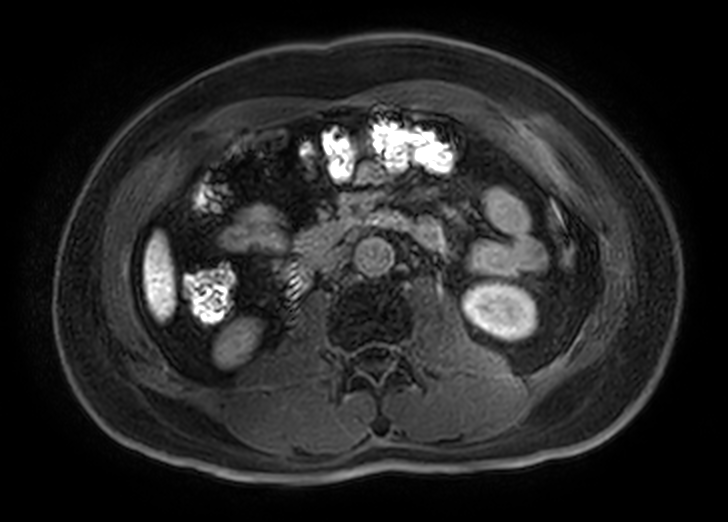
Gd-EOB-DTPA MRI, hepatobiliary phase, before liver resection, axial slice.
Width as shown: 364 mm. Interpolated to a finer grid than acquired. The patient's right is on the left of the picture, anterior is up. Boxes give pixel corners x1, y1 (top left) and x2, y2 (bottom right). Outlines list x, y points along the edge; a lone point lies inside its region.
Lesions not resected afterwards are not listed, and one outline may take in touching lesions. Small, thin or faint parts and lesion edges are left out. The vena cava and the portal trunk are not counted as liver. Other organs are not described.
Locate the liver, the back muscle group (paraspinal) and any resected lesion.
Liver: x1=144 y1=234 x2=173 y2=317. Right back muscle group (paraspinal): x1=224 y1=386 x2=377 y2=453. The left back muscle group (paraspinal) is seen at x1=382 y1=376 x2=527 y2=443.
No lesion that was later resected is cut by this slice.